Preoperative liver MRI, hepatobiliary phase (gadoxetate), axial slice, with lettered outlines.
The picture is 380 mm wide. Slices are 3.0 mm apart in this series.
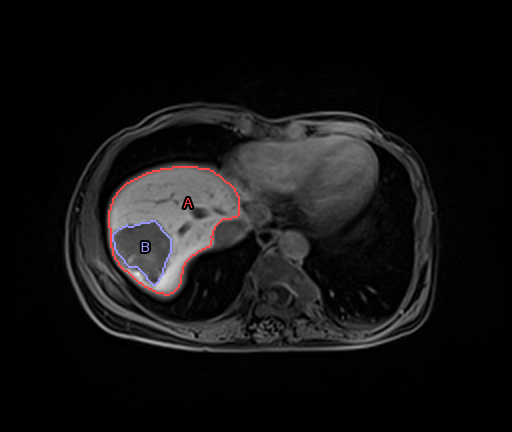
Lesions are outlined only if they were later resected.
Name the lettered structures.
A: liver
B: focal liver lesion (later resected)